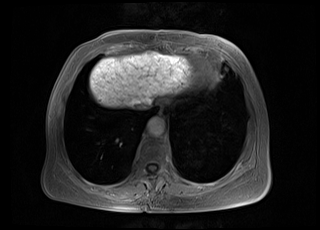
Gadoxetic acid (Gd-EOB-DTPA) enhanced liver MRI, hepatobiliary phase: 6 axial slices through the liver, ordered from head to feet.
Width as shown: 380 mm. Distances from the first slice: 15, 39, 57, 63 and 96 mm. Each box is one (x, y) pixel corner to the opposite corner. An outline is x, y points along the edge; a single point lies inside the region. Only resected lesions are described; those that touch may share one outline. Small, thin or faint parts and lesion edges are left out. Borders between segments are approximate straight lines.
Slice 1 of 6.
Seen here: segments II, IV and VIII.
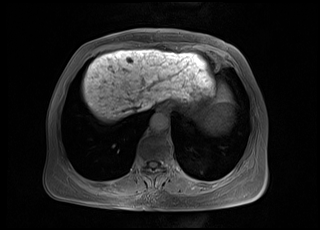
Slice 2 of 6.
Seen here: segments I, II, IV, VII and VIII.
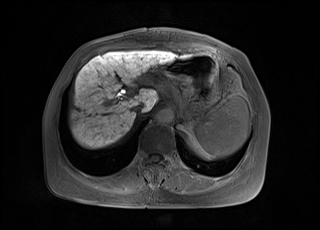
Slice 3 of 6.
Seen here: segments I, III, IV, VII and VIII.
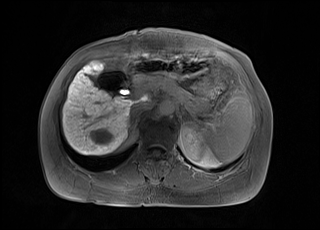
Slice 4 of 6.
Seen here: segments IV, V and VI. Lesion at (90, 127) to (113, 148), located in segment VI, measuring 30 mm on this slice, hypointense to the surrounding liver.
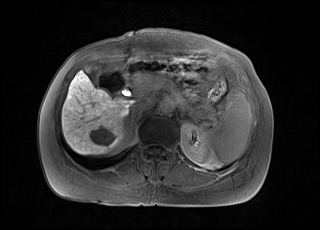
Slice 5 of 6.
Seen here: segments V and VI. Lesion at (89, 125) to (116, 146), lying in segment VI, 34 mm across on this slice, hypointense to the surrounding liver.
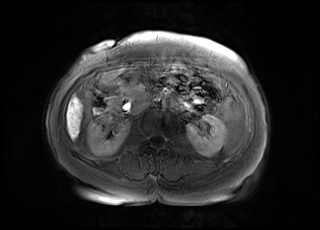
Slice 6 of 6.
Seen here: the liver.
Impression: lesion in segment VI, up to 34 mm across; later resected.